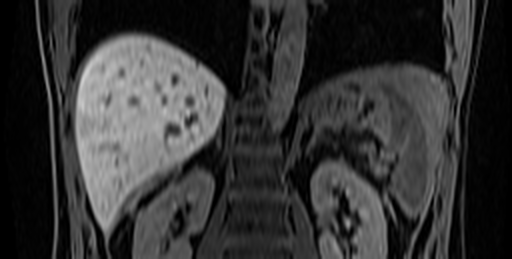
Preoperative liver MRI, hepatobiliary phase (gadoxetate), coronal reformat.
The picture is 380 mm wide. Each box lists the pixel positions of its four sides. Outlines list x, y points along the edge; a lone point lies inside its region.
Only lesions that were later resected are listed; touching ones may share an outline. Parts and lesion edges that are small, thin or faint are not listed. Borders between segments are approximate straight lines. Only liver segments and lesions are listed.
S6 lies at outline (75, 117) (220, 117) (221, 120) (209, 140) (201, 142) (200, 149) (185, 154) (174, 173) (163, 173) (133, 205) (117, 207) (119, 213) (113, 215) (113, 229) (109, 241) (105, 242) (80, 168). S7 lies at outline (133, 28) (168, 40) (185, 57) (203, 61) (213, 69) (225, 86) (227, 104) (223, 116) (78, 116) (78, 110) (74, 108) (78, 82) (92, 49) (105, 36) (131, 32).
No resected lesion lies on this slice.